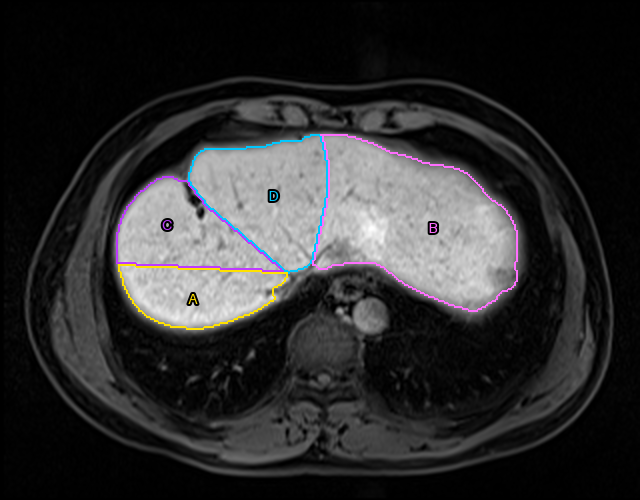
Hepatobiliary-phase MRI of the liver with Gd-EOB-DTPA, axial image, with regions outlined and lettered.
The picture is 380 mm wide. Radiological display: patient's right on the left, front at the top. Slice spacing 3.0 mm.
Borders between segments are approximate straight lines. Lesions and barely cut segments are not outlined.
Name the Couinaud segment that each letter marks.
A: segment VII (right posterior section, superior)
B: segment II (left lateral section, superior)
C: segment VIII (right anterior section, superior)
D: segment IV (left medial section)